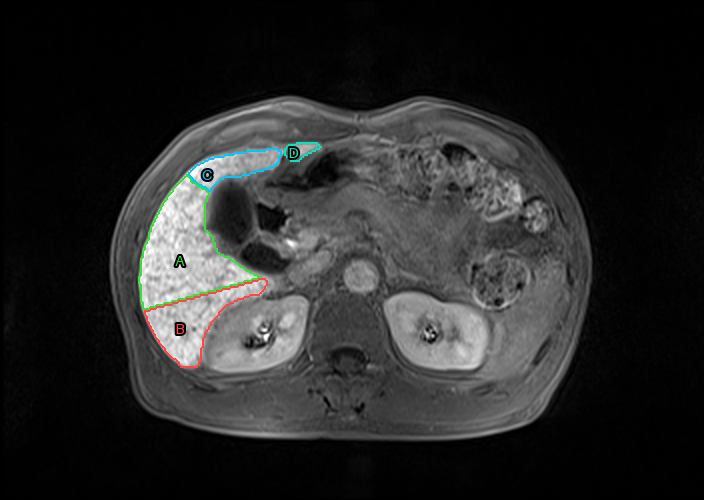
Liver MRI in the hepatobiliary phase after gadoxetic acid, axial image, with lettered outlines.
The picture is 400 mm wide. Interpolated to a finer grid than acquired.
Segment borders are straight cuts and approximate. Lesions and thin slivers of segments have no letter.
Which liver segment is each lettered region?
A: segment V
B: segment VI
C: segment IV
D: segment III